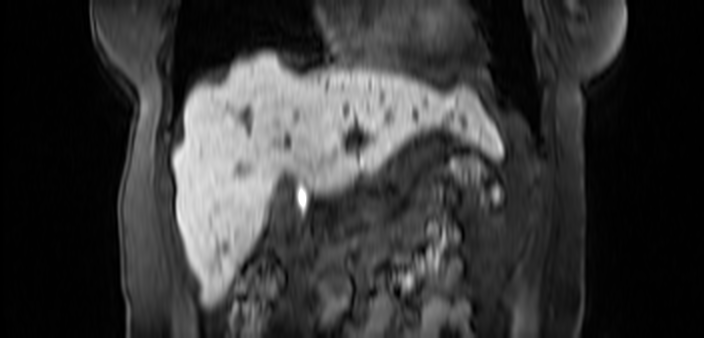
Preoperative liver MRI, hepatobiliary phase (gadoxetate), coronal reformatted image.
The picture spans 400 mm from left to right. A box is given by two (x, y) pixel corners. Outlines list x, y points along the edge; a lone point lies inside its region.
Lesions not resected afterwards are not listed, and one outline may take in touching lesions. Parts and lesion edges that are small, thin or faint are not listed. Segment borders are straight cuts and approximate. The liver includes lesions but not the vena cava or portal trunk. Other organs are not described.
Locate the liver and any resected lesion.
The liver is seen at outline (257, 53) (276, 53) (297, 79) (317, 69) (386, 69) (420, 79) (435, 95) (454, 95) (463, 85) (499, 128) (503, 162) (439, 126) (415, 131) (376, 173) (360, 169) (335, 194) (314, 194) (294, 173) (279, 173) (225, 294) (205, 305) (174, 215) (172, 154) (190, 91).
This slice passes through no resected lesion.